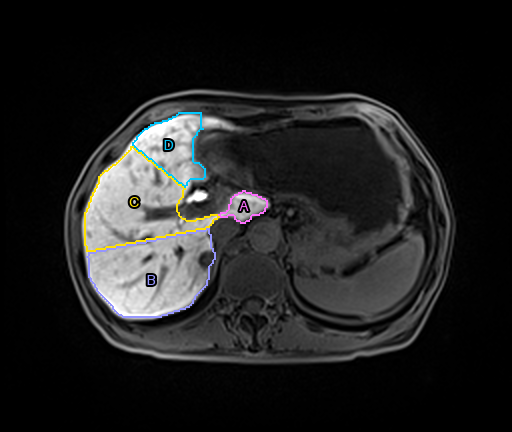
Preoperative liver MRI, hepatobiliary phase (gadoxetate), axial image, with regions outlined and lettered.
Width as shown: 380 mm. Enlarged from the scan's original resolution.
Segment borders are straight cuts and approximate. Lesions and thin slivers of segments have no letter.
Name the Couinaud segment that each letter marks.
A: segment I
B: segment VI
C: segment V
D: segment IV